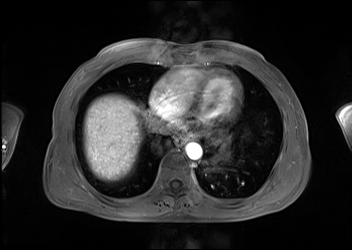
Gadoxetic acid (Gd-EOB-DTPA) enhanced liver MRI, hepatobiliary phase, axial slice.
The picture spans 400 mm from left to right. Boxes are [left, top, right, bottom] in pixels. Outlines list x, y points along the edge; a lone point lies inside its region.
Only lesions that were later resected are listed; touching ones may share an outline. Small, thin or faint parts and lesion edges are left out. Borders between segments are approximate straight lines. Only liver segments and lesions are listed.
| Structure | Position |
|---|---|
| segment IV | outline 113,95 120,96 131,102 136,107 136,111 132,110 109,96 |
| segment VII | outline 139,135 139,142 133,162 123,175 113,179 104,178 99,176 93,170 87,155 |
| segment VIII | outline 107,96 135,112 138,135 87,154 85,145 85,123 88,110 96,100 |